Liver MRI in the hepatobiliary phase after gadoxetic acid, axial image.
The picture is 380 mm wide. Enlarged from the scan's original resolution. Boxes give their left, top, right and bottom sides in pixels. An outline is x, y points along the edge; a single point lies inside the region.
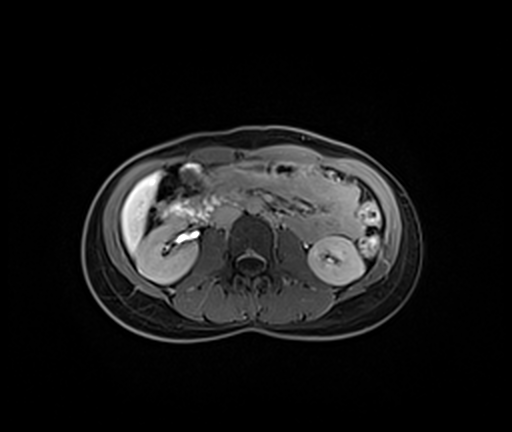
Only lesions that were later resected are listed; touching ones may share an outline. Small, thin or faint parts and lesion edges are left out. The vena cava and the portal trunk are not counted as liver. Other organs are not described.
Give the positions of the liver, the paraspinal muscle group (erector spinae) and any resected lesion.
The liver is seen at outline (152, 174) (157, 176) (155, 191) (153, 192) (153, 197) (149, 202) (149, 207) (147, 208) (145, 217) (143, 218) (143, 231) (141, 232) (141, 237) (137, 242) (135, 251) (132, 253) (126, 245) (126, 240) (124, 239) (124, 228) (122, 227) (122, 212) (124, 211) (124, 204) (126, 203) (128, 196) (132, 193) (132, 190) (144, 178) (147, 178). The right paraspinal muscle group (erector spinae) lies at outline (204, 282) (219, 284) (224, 294) (243, 292) (247, 302) (247, 309) (243, 312) (245, 319) (243, 321) (214, 323) (205, 317) (203, 319) (192, 319) (180, 313) (174, 305) (174, 298) (184, 292) (199, 290). The left paraspinal muscle group (erector spinae) is seen at outline (288, 286) (301, 286) (306, 290) (329, 292) (333, 296) (333, 305) (313, 321) (306, 321) (305, 317) (287, 323) (262, 321) (260, 319) (260, 312) (262, 311) (260, 298) (264, 295) (264, 292) (279, 294).
This slice passes through no resected lesion.